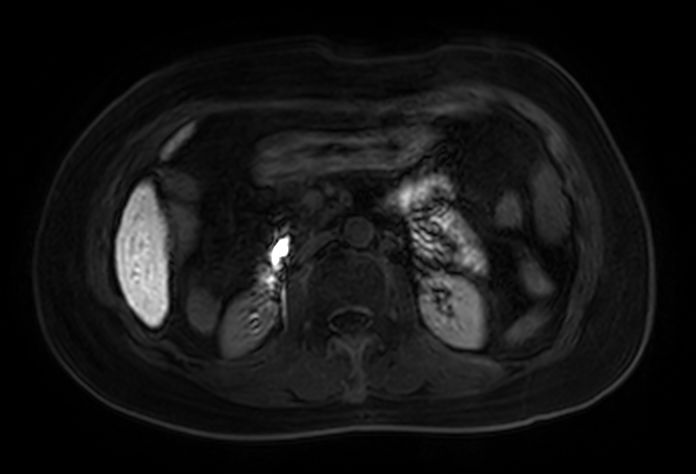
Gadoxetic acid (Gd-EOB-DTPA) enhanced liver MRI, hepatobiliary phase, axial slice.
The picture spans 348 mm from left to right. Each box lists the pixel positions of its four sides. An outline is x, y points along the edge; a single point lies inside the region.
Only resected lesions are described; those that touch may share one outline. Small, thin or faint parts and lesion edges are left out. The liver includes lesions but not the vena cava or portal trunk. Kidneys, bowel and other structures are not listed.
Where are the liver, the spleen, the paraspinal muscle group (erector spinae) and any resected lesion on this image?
The liver is seen at outline (146, 180) (165, 230) (167, 303) (157, 323) (148, 323) (132, 307) (118, 275) (118, 234) (124, 212) (132, 194). Spleen: outline (544, 164) (557, 172) (561, 195) (569, 204) (567, 221) (559, 237) (544, 237) (536, 229) (536, 176). Right paraspinal muscle group (erector spinae): (309, 376). The left paraspinal muscle group (erector spinae) occupies outline (414, 334) (442, 356) (493, 360) (499, 366) (499, 381) (485, 393) (467, 397) (438, 397) (429, 381) (422, 381) (415, 391) (380, 389) (370, 375) (372, 362).